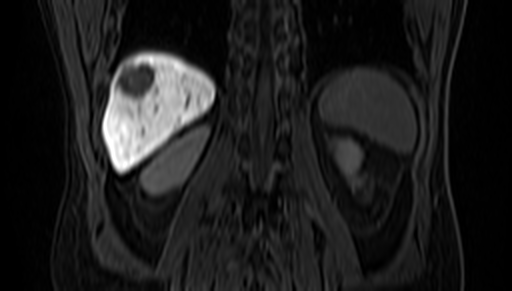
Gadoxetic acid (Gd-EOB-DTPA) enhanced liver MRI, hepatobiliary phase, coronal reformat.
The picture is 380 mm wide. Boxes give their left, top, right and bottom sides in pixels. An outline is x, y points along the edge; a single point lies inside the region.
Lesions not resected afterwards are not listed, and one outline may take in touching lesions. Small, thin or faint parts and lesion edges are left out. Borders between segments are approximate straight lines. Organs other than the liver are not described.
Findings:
- Segment VI: outline (115, 81) (210, 81) (213, 86) (213, 99) (204, 112) (189, 120) (187, 124) (175, 128) (156, 149) (152, 149) (136, 165) (124, 169) (121, 173) (110, 156) (102, 132) (110, 90)
- Segment VII: outline (140, 53) (165, 53) (167, 57) (177, 57) (185, 65) (191, 65) (193, 69) (205, 73) (209, 80) (116, 80) (122, 65) (138, 57)
- Liver lesion: outline (128, 65) (153, 65) (155, 69) (151, 91) (142, 104) (123, 104) (118, 90) (114, 87) (120, 83) (116, 79) (122, 75) (120, 69) (126, 69); lying in segments VI and VII; 37 mm across on this slice; hypointense relative to the liver